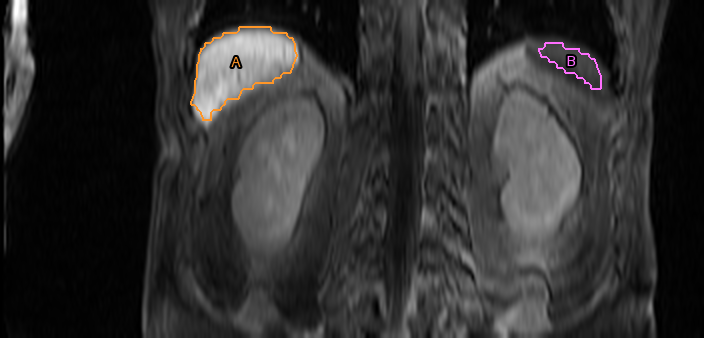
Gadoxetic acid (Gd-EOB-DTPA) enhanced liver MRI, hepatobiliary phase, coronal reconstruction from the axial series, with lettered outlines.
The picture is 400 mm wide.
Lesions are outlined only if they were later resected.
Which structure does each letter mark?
A: liver
B: spleen